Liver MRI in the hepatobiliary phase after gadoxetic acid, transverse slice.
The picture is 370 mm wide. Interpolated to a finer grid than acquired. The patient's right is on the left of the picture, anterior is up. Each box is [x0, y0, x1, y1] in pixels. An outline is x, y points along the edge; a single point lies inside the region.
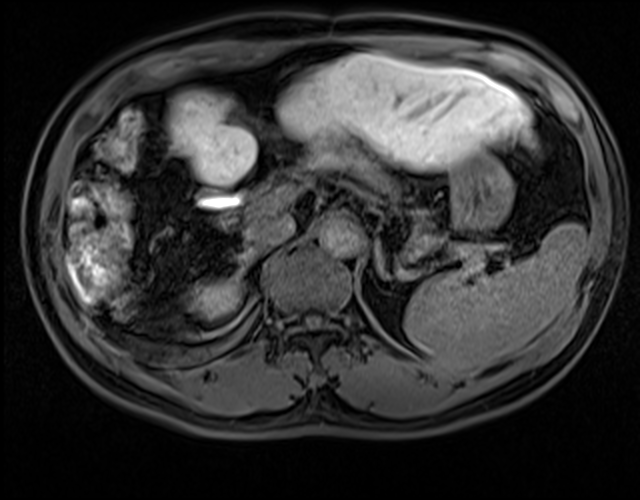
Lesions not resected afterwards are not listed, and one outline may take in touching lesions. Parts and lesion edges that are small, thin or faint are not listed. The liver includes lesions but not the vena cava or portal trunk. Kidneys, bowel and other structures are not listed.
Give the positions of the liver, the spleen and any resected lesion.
The liver is seen at outline 196,94 229,102 247,122 245,129 255,140 251,167 231,183 214,183 202,177 192,154 176,143 172,131 174,108 180,100 and outline 356,54 383,56 420,68 469,70 481,74 509,90 523,104 527,117 519,127 482,141 473,151 455,161 423,167 384,153 365,135 355,131 344,131 325,139 292,133 280,119 284,98 320,70. The spleen lies at outline 562,226 579,228 581,263 561,307 541,329 491,357 467,363 444,361 410,337 406,310 410,298 424,286 434,280 459,280 473,286 499,278 523,266 538,253 546,236. Focal liver lesion: outline 228,106 233,106 237,110 237,113 247,122 247,125 243,129 240,129 239,127 236,127 235,129 232,129 231,127 224,127 220,123 220,120 224,115 224,110, measuring 16 mm on this slice, hypointense to the surrounding liver.